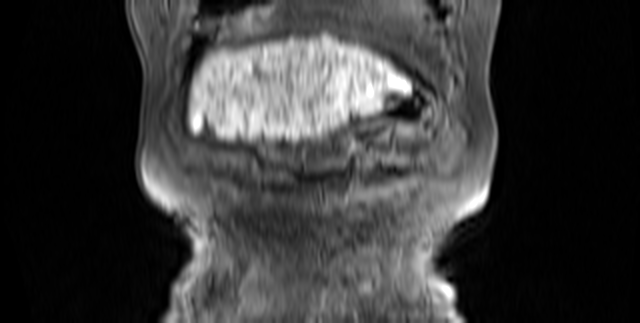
Preoperative liver MRI, hepatobiliary phase (gadoxetate), coronal reconstruction from the axial series.
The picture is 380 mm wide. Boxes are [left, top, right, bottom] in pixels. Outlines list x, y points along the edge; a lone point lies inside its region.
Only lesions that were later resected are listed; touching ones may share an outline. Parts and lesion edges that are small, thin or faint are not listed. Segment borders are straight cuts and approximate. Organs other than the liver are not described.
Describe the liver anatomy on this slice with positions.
S2 lies at outline 311,35 330,35 332,40 340,40 342,45 362,45 373,56 387,61 395,71 403,71 409,77 409,84 285,85 284,41 309,40. S3 lies at outline 283,85 407,86 407,94 381,90 378,110 351,110 332,130 299,135 296,140 221,135 208,120 223,111 240,111 245,86. S4 lies at outline 273,40 283,41 283,84 245,85 241,92 240,110 223,110 220,115 209,115 198,130 193,130 190,124 192,82 208,56 214,56 217,50 245,50 247,45 271,45.